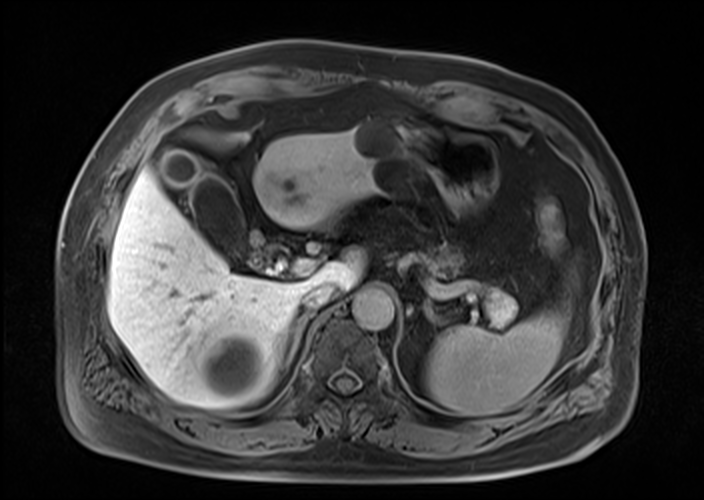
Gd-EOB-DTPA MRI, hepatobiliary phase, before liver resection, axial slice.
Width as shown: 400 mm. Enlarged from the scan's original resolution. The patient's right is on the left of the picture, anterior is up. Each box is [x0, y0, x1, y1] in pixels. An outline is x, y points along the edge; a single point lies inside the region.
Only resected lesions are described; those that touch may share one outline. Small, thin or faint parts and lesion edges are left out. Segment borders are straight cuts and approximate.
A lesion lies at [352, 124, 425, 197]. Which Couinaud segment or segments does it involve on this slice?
Couinaud segment III.
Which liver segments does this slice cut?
Couinaud segments I, III, V and VI.
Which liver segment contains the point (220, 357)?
Couinaud segment VI.
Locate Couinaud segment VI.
[108, 306, 295, 409].
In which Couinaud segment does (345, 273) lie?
Couinaud segment I.